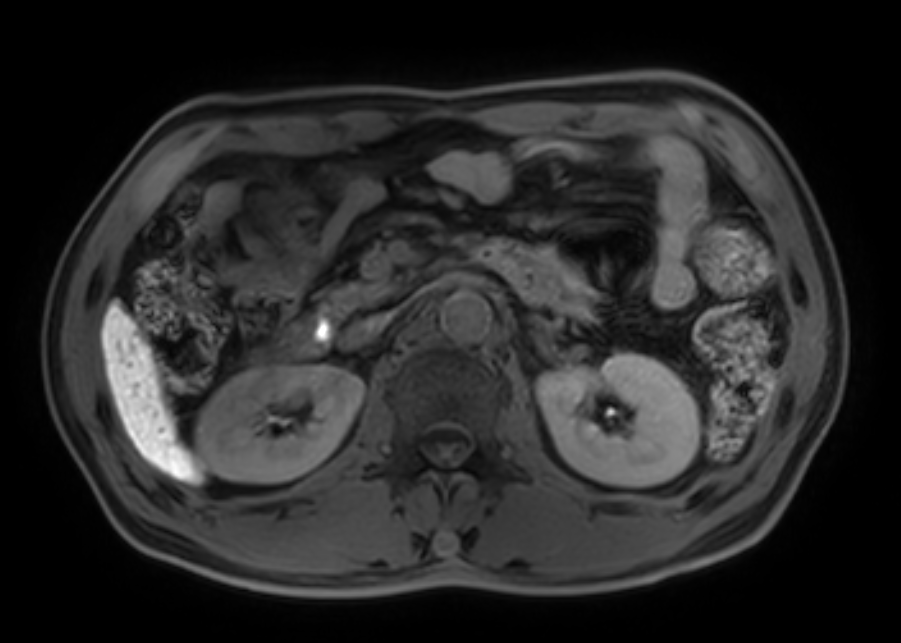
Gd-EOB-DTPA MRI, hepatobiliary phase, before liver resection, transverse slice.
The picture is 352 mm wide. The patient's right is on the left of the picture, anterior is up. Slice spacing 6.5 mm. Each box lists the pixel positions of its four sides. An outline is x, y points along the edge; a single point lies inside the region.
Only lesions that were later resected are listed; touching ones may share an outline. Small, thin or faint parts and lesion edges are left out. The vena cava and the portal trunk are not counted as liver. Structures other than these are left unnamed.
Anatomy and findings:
- Liver: outline (113, 307) (128, 318) (147, 351) (159, 400) (176, 443) (192, 465) (192, 478) (177, 477) (150, 461) (126, 429) (109, 379) (102, 342) (104, 321)
- Right paraspinal muscle group: outline (359, 483) (390, 485) (399, 517) (425, 488) (439, 495) (442, 525) (437, 532) (431, 525) (426, 537) (411, 534) (408, 552) (421, 555) (413, 565) (377, 558) (349, 568) (292, 567) (238, 551) (212, 531) (227, 516) (288, 517)
- Left paraspinal muscle group: outline (514, 486) (552, 488) (598, 519) (648, 516) (679, 523) (651, 549) (617, 562) (561, 568) (511, 556) (501, 565) (488, 563) (475, 554) (477, 525) (462, 531) (457, 522) (459, 498) (477, 487) (491, 519)
No resected lesion lies on this slice.